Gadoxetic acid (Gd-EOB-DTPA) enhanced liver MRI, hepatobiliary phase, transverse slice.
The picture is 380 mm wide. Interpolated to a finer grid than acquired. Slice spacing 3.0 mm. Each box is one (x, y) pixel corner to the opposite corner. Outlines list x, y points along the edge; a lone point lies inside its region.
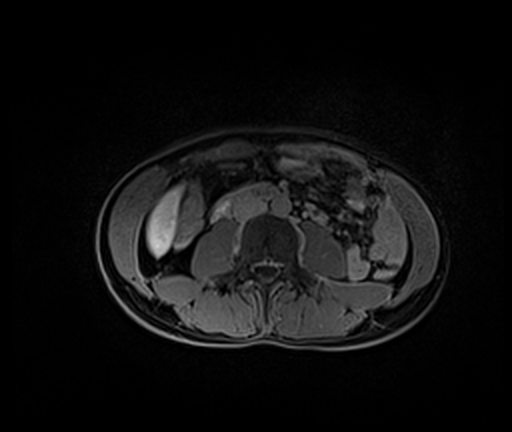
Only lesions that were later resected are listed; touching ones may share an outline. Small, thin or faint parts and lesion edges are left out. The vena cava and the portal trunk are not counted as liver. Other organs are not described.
The liver is seen at outline 172,190 179,190 179,201 177,202 177,211 175,212 175,223 173,224 173,235 171,236 169,247 161,255 156,255 152,251 150,242 148,241 148,228 150,227 150,220 152,219 152,214 154,213 156,206 162,201 162,198. The right paraspinal musculature lies at outline 210,290 215,290 220,300 227,296 231,302 235,292 238,298 251,304 255,324 253,335 228,335 221,331 206,333 197,325 188,327 174,311 180,304 191,308 196,298 203,298. The left paraspinal musculature occupies outline 302,290 307,292 308,302 314,292 319,292 348,310 365,310 367,315 337,337 288,339 280,331 280,304 286,296 299,296.
No lesion that was later resected is cut by this slice.